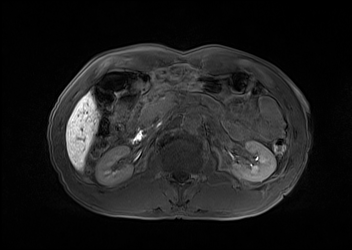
Preoperative liver MRI, hepatobiliary phase (gadoxetate), axial slice.
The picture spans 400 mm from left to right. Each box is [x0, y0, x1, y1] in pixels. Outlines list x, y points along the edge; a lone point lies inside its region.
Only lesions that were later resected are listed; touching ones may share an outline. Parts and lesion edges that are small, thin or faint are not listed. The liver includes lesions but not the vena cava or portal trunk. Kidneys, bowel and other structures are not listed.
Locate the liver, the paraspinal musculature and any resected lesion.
Liver: outline 89,91 94,97 98,108 99,126 92,144 87,152 83,173 80,173 71,163 68,155 66,146 66,124 76,104. The right paraspinal musculature occupies outline 158,177 160,177 176,192 176,198 168,204 169,206 166,210 163,210 160,207 149,210 117,210 105,205 99,196 101,194 113,192 136,183 148,183. Left paraspinal musculature: outline 209,183 228,186 232,189 248,189 257,195 258,202 247,208 230,212 214,212 200,208 192,211 187,210 187,205 183,200 182,193 195,184.
No lesion that was later resected is cut by this slice.